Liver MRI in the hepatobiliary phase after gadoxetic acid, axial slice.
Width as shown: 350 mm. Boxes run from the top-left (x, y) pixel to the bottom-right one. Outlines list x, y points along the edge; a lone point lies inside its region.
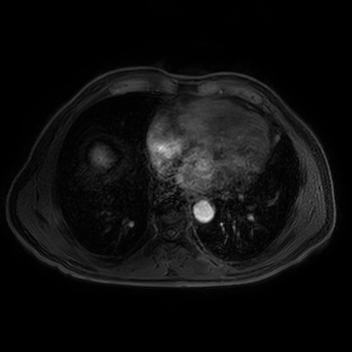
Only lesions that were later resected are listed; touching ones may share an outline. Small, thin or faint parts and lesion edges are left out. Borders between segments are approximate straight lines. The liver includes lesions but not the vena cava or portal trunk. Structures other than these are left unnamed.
The liver is seen at (92, 148) to (108, 165).
This slice passes through no resected lesion.